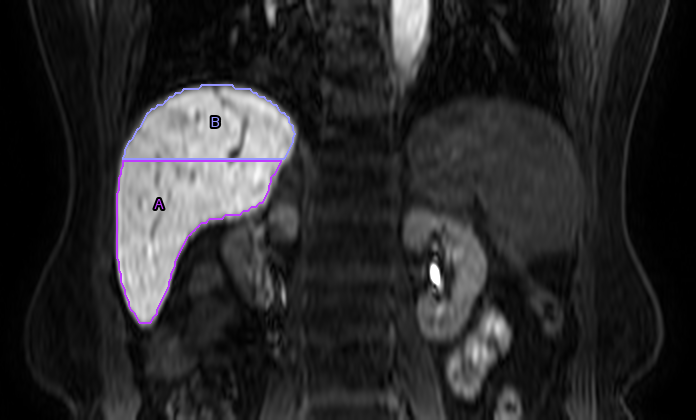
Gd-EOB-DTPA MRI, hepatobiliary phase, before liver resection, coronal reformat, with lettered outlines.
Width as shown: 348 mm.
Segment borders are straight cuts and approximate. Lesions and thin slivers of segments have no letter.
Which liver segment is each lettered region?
A: S6
B: S7